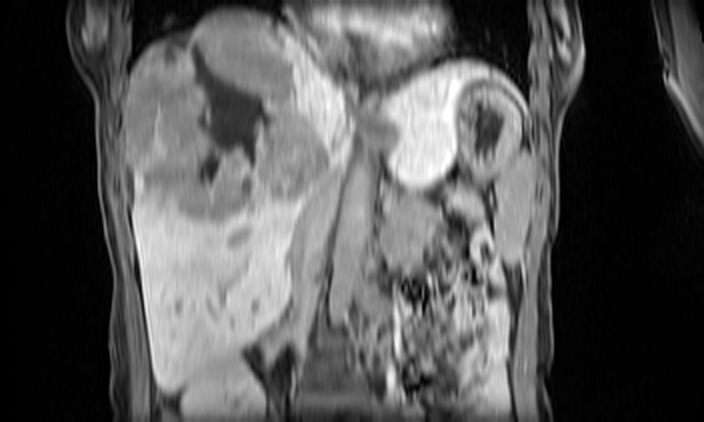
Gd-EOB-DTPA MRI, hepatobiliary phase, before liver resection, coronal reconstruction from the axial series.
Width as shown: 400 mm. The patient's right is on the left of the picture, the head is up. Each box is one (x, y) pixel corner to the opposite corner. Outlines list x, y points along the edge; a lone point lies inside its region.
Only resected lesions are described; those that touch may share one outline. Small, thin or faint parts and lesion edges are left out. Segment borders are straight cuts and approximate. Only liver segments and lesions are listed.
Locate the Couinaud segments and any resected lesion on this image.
S2: outline 434,69 487,69 487,77 469,78 467,88 459,91 451,167 430,189 405,189 388,167 390,149 400,138 380,101 409,84 413,74. S5: outline 208,232 291,232 285,259 291,265 291,283 287,304 279,320 274,326 267,326 252,342 245,342 237,352 229,352 226,358 217,358 214,363 208,363. S6 occupies outline 134,232 207,232 207,367 199,368 190,379 185,379 172,395 158,388 152,373. S7: outline 208,11 207,231 134,231 134,170 124,167 124,143 128,135 124,130 124,112 128,104 130,75 144,48 151,42 190,32. S8 occupies outline 225,5 248,5 286,21 281,30 305,43 319,72 330,74 341,91 345,167 331,170 292,231 208,231 210,11. The focal liver lesion lies at outline 225,5 248,5 297,38 287,51 303,64 299,114 311,117 333,154 329,177 294,205 234,215 135,215 136,175 124,167 134,69 145,47 190,32, located in S7 and S8, 136 mm across on this slice, darker than the surrounding parenchyma.